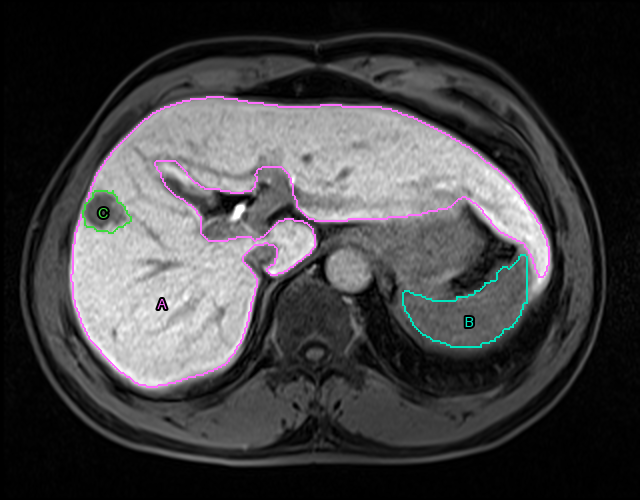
Gd-EOB-DTPA MRI, hepatobiliary phase, before liver resection, transverse slice, with lettered outlines.
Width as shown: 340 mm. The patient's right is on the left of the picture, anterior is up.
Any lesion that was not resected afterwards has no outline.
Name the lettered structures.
A: liver
B: spleen
C: hepatic lesion (later resected)